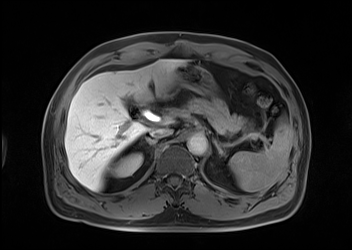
Gd-EOB-DTPA MRI, hepatobiliary phase, before liver resection, axial image.
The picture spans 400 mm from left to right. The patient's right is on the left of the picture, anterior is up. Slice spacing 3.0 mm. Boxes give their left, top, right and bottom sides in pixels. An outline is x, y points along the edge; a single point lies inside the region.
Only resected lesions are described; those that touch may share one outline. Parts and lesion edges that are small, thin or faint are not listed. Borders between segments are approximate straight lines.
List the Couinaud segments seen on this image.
S3, S4, S5 and S6.
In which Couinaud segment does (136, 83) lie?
S4.
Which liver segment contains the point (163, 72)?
S3.